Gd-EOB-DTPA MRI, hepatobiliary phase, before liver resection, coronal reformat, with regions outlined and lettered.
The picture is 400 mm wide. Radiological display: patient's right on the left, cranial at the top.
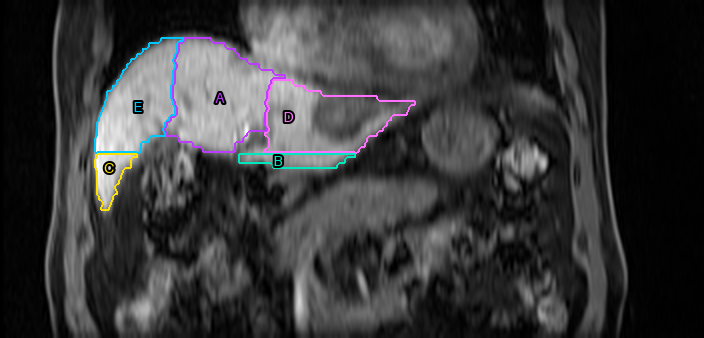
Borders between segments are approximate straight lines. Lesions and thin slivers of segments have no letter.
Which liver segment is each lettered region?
A: S4
B: S3
C: S5
D: S2
E: S8